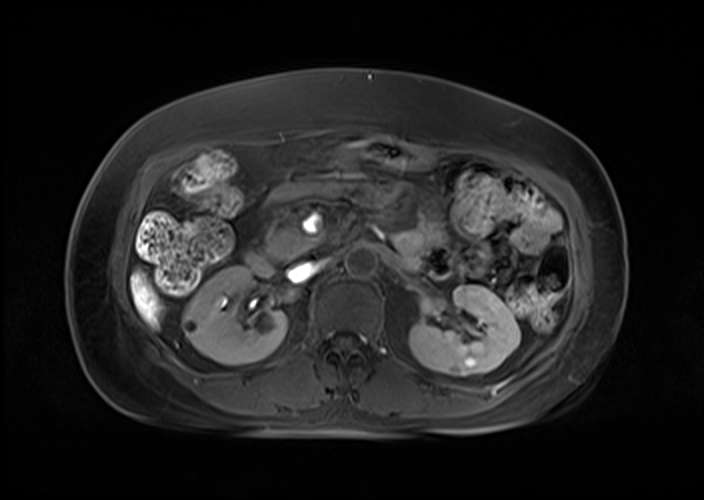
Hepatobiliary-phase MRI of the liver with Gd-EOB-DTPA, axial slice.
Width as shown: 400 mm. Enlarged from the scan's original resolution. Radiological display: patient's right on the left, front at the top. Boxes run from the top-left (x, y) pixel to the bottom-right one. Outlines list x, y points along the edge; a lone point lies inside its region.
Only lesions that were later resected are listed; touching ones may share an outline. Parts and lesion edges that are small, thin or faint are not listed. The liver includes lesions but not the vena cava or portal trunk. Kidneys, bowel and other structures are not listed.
The liver occupies (130, 266) to (161, 331). Right paraspinal muscle group: (297, 385). The left paraspinal muscle group occupies (350, 362) to (479, 415).
No resected lesion lies on this slice.